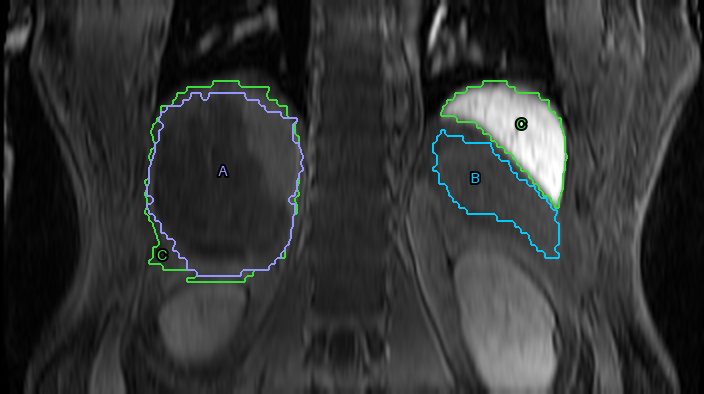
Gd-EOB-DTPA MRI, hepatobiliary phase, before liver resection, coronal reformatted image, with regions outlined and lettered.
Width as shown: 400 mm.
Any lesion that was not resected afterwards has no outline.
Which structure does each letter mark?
A: hepatic lesion (later resected)
B: spleen
C: liver